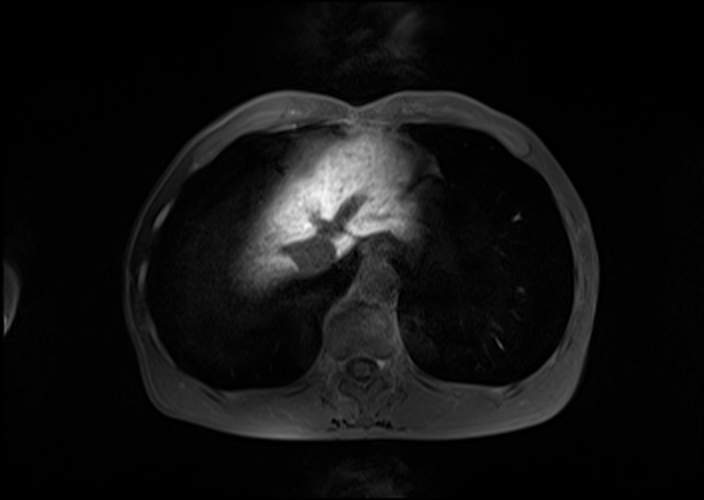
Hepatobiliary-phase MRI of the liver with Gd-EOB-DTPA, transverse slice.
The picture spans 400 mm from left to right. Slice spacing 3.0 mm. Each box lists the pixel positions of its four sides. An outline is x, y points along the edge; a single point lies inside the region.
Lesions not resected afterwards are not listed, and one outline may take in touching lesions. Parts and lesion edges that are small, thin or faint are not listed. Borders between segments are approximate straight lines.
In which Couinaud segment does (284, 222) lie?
Segment VIII.
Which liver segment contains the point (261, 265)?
Segment VII.
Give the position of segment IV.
Outline (354, 134) (359, 134) (359, 139) (341, 216) (341, 231) (330, 239) (294, 199) (288, 186) (330, 146).
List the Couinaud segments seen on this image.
Segments I, II, IV, VII and VIII.
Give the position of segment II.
Outline (362, 132) (381, 132) (395, 140) (405, 152) (415, 190) (415, 235) (411, 237) (400, 237) (391, 231) (374, 231) (361, 237) (340, 233).